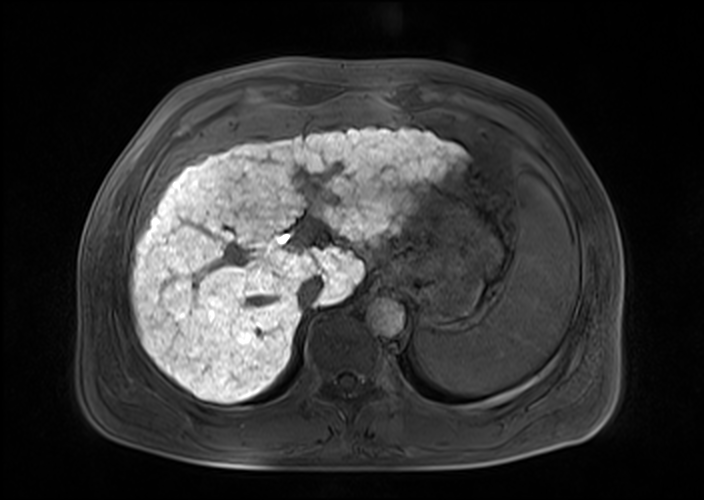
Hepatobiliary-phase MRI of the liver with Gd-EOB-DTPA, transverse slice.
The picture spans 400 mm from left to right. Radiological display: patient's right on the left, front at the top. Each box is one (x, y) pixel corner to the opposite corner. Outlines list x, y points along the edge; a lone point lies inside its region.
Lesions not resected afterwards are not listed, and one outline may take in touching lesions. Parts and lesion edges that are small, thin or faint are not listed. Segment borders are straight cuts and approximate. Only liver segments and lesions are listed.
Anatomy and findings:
- Couinaud segment I: outline 326,246 351,250 363,264 363,277 359,285 335,305 318,303 318,294 322,291 320,278 312,275 304,279 298,267 298,254 310,248
- Couinaud segment III: outline 350,126 411,126 431,130 436,136 465,148 471,161 457,177 432,185 419,200 413,217 405,222 397,235 379,245 352,245 318,217 302,141 302,136 312,132 343,130
- Couinaud segment IV: outline 296,136 303,142 317,215 298,215 283,232 283,239 176,179 184,170 236,146 289,140
- Couinaud segment VII: outline 278,298 295,298 299,310 289,361 269,389 245,401 212,403 200,399 168,377 140,341 136,306
- Couinaud segment VIII: outline 176,180 283,240 287,249 297,254 297,267 303,278 295,297 136,305 132,277 136,267 136,246 158,202
This slice passes through no resected lesion.